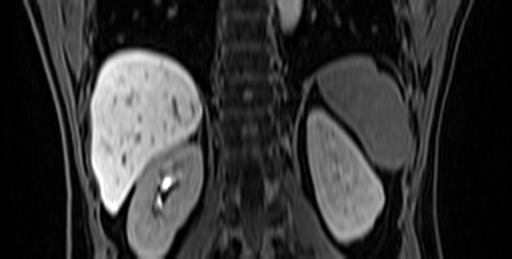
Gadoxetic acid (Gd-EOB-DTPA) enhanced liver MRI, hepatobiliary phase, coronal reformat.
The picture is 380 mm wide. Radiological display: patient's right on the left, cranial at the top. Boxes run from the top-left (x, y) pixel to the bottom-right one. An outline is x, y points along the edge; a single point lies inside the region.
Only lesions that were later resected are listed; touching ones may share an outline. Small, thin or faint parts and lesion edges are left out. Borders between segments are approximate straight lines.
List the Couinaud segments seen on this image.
Segments VI and VII.
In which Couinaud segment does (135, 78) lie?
Segment VII (right posterior section, superior).
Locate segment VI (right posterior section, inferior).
Outline 92,105 201,106 195,132 178,145 172,145 170,149 156,153 145,163 141,172 133,179 115,213 104,205 100,183 92,164.
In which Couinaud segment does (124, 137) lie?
Segment VI (right posterior section, inferior).